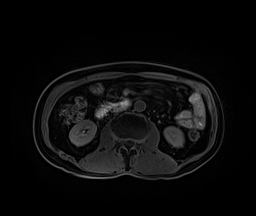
Gd-EOB-DTPA MRI, hepatobiliary phase, before liver resection, axial slice.
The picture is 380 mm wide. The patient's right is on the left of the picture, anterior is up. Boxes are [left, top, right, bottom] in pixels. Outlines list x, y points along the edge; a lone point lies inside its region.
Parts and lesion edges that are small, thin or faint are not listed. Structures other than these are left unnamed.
{"right paraspinal musculature": "[80, 149, 124, 172]", "left paraspinal musculature": "[130, 149, 176, 174]"}